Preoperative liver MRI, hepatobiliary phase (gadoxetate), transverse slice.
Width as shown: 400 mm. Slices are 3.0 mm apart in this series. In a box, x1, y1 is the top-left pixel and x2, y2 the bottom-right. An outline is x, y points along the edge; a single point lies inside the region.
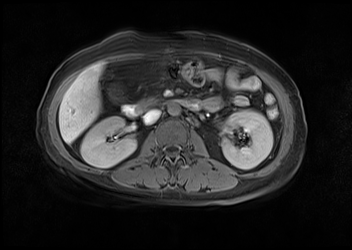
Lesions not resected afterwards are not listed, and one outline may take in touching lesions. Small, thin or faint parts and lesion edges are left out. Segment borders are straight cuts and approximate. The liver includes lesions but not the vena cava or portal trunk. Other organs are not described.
The liver lies at x1=59 y1=62 x2=104 y2=143. The right paraspinal muscle group (erector spinae) lies at x1=112 y1=165 x2=167 y2=189. The left paraspinal muscle group (erector spinae) is seen at x1=177 y1=162 x2=235 y2=191.
This slice passes through no resected lesion.